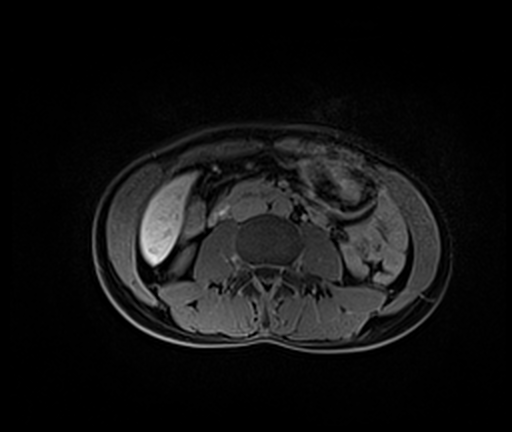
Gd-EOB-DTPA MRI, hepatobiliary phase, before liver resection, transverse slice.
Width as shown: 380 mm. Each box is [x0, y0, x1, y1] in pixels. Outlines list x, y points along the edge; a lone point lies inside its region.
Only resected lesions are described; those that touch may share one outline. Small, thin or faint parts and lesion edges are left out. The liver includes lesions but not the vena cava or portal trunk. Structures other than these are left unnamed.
Liver: outline 182,176 193,176 193,181 183,200 179,231 167,255 161,261 152,263 142,249 142,224 146,210 152,198 164,186. The right paraspinal musculature is seen at outline 226,290 230,302 238,290 244,298 253,298 257,331 249,335 198,333 172,317 174,308 195,308 202,296 217,292 221,298. The left paraspinal musculature is seen at outline 300,298 309,298 318,306 322,302 329,302 340,310 365,312 367,319 353,335 341,339 288,337 282,333 282,310 290,304 295,304.
No resected lesion lies on this slice.